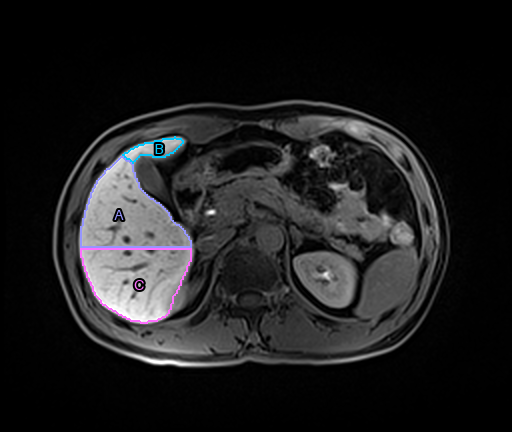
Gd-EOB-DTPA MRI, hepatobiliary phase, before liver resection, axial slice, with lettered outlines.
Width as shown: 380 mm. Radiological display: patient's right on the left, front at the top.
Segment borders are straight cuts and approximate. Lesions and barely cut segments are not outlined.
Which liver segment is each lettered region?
A: segment 5
B: segment 4
C: segment 6